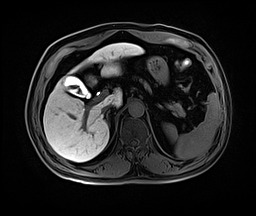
Gd-EOB-DTPA MRI, hepatobiliary phase, before liver resection, axial slice.
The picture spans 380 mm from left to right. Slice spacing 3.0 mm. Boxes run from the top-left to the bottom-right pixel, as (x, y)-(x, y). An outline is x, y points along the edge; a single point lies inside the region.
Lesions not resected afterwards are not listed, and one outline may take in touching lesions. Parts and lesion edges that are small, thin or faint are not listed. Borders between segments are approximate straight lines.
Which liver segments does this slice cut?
Segments I, III, IV, V and VI.
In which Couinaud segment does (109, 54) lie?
Segment III (left lateral section, inferior).
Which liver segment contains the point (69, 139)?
Segment VI (right posterior section, inferior).